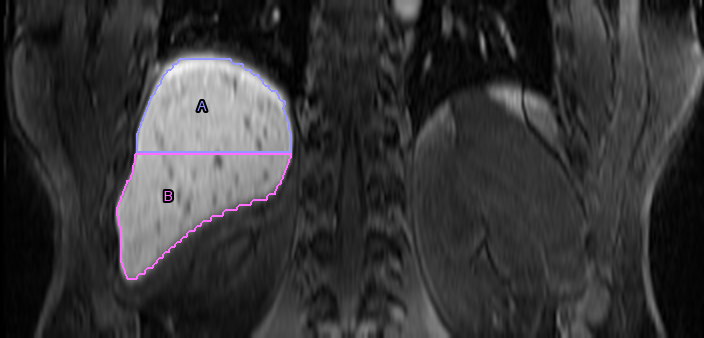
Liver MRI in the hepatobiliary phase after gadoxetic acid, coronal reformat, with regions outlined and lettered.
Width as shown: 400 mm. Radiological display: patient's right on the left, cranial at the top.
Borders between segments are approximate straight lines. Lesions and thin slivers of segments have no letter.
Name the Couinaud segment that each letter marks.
A: Couinaud segment VII
B: Couinaud segment VI